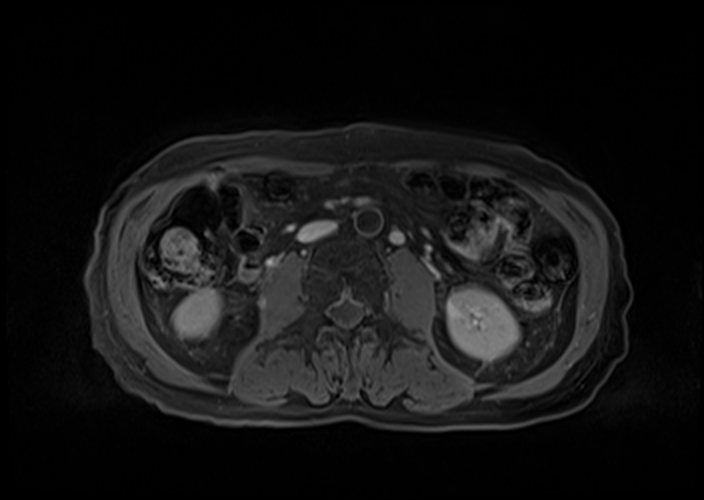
Gadoxetic acid (Gd-EOB-DTPA) enhanced liver MRI, hepatobiliary phase, axial image.
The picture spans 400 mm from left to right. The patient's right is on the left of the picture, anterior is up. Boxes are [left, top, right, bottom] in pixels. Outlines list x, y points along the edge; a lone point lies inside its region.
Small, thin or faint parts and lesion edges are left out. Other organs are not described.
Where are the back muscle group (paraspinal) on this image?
The right back muscle group (paraspinal) occupies outline 284,346 288,352 303,346 304,368 314,352 331,352 339,366 333,379 341,387 327,401 310,399 293,387 281,403 242,399 234,380 265,368 266,358. The left back muscle group (paraspinal) lies at outline 368,344 383,348 386,366 398,348 409,346 432,370 469,384 475,393 467,401 439,411 410,407 414,394 409,389 394,393 387,403 372,401 368,397 370,374 364,367.